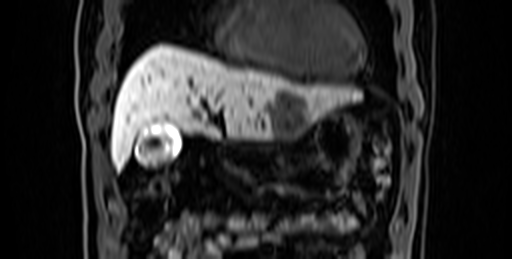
Gd-EOB-DTPA MRI, hepatobiliary phase, before liver resection, coronal reformat.
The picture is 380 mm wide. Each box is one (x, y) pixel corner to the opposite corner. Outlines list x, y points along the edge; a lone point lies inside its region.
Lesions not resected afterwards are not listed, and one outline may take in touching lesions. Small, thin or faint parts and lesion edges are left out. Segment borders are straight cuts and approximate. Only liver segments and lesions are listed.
{"segment II": "outline 222,61 225,65 235,65 237,73 240,69 271,69 299,85 336,81 339,85 358,89 363,99 353,100 351,104 337,104 332,109 224,108", "segment III": "outline 224,109 330,109 331,112 321,116 313,128 307,128 304,133 300,133 296,141 277,141 275,137 270,141 257,141 255,137 232,137 230,140 226,136", "segment IV": "outline 152,45 177,45 221,61 223,112 216,116 211,108 209,120 225,136 185,133 178,124 146,124 144,57", "segment V": "outline 112,146 131,146 129,150 131,156 122,169 117,169 114,164 114,150", "segment VIII": "outline 144,53 143,99 147,102 145,128 141,128 135,134 132,145 112,145 116,98 120,95 126,74 134,61", "liver lesion": "outline 275,89 292,89 295,93 305,94 307,108 303,110 303,116 307,118 307,124 303,126 305,132 300,133 296,141 277,141 272,136 270,106 276,104; in segment III, partly also segment II; measuring 42 mm on this slice; darker than the surrounding parenchyma"}